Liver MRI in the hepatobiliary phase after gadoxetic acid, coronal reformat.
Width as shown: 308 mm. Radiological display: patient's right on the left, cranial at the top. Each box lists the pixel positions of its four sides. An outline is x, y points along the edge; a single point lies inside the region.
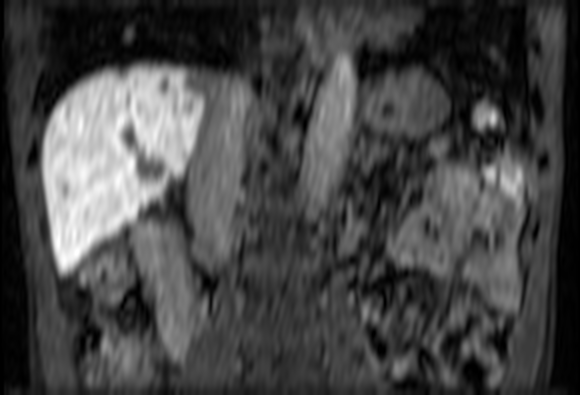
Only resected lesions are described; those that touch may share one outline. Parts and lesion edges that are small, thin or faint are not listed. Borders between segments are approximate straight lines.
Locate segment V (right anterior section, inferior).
left=42, top=165, right=183, bottom=269.
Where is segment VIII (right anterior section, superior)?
left=42, top=66, right=203, bottom=164.
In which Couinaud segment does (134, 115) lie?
Segment VIII (right anterior section, superior).
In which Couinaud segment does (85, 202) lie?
Segment V (right anterior section, inferior).
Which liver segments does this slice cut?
Segments V and VIII.
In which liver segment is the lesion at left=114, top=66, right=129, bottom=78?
Segment VIII.